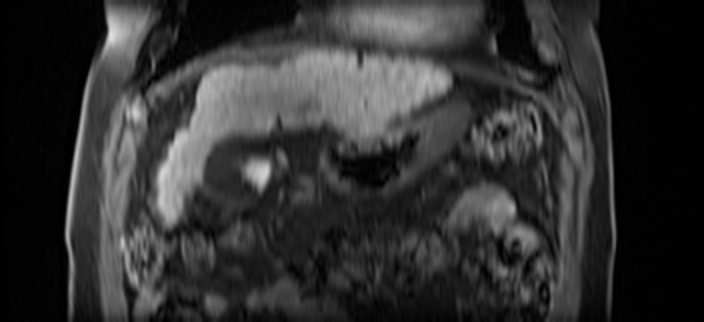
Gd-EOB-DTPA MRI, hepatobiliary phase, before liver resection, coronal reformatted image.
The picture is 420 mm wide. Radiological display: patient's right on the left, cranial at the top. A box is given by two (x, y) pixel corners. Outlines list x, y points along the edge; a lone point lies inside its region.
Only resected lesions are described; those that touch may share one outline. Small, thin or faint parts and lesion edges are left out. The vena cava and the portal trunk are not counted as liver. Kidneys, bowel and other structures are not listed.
{"liver": "outline (309, 50) (418, 55) (420, 65) (451, 71) (451, 89) (424, 100) (416, 110) (401, 110) (386, 130) (347, 130) (344, 135) (336, 130) (283, 130) (278, 116) (266, 135) (221, 135) (177, 220) (166, 225) (164, 212) (156, 209) (158, 167) (168, 159) (176, 132) (192, 119) (200, 81) (212, 66) (277, 70) (289, 55) (307, 55)"}
No resected lesion lies on this slice.